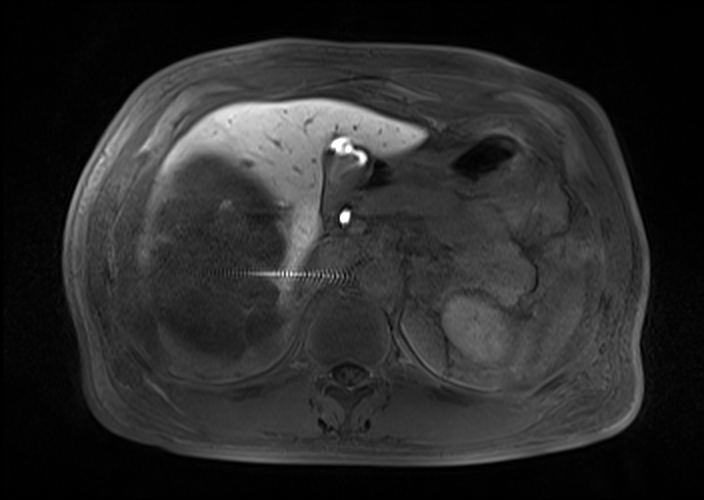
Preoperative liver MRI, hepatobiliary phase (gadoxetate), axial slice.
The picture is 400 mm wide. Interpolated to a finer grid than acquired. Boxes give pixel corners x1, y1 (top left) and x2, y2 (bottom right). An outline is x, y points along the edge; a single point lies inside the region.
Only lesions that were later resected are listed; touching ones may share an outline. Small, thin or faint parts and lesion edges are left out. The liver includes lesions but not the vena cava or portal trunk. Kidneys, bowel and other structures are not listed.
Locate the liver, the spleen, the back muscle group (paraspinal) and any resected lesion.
The liver lies at outline 298,98 357,102 386,118 413,122 429,139 411,151 382,159 373,149 334,133 323,144 319,239 297,268 283,304 289,326 283,355 271,367 247,377 219,381 180,377 152,353 136,313 136,246 156,172 176,142 208,112 242,100. The spleen is seen at outline 566,298 581,298 583,300 577,323 571,330 571,335 567,338 565,345 557,353 546,353 544,355 548,322 552,321 552,316 556,313 556,310 562,309. The right back muscle group (paraspinal) is seen at (293, 413). The left back muscle group (paraspinal) occupies outline 394,382 411,382 429,396 430,402 438,404 531,404 533,411 515,429 479,443 376,439 368,435 369,429 361,433 356,431 352,425 354,406 364,398 375,398 384,386. Hepatic lesion: outline 192,144 209,144 249,158 291,212 293,249 279,282 281,303 287,312 285,347 269,363 233,375 200,369 154,327 142,272 136,265 144,253 142,234 162,174, 134 mm across on this slice, darker than the surrounding parenchyma.